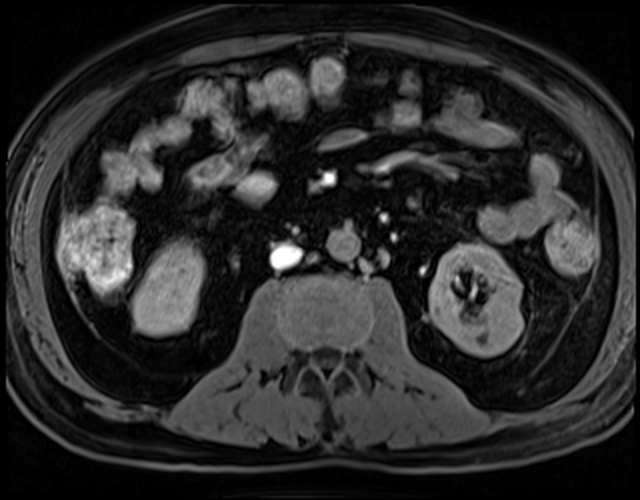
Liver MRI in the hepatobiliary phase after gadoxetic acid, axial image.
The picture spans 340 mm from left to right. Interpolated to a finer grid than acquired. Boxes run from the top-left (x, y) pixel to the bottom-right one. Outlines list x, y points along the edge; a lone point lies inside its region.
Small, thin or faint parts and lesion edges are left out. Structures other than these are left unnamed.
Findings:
- Right paraspinal muscle group: (174, 376) to (317, 445)
- Left paraspinal muscle group: (336, 382) to (483, 443)